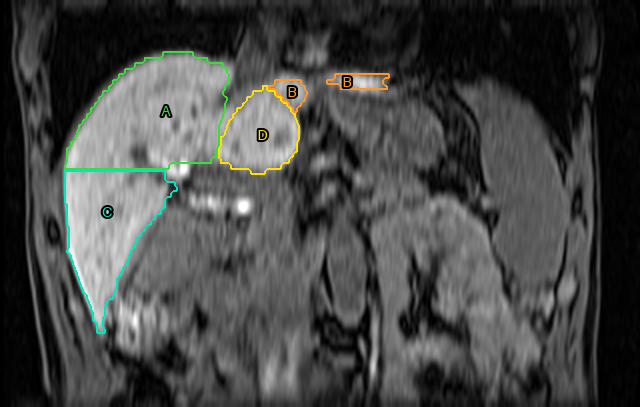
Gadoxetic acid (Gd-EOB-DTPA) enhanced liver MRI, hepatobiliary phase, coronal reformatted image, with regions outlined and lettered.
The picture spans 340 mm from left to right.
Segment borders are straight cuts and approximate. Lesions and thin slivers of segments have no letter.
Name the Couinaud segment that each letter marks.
A: Couinaud segment VIII
B: Couinaud segment II
C: Couinaud segment V
D: Couinaud segment I